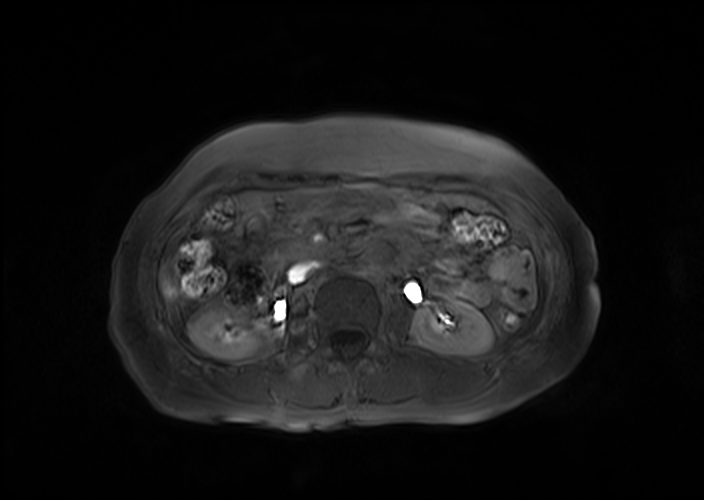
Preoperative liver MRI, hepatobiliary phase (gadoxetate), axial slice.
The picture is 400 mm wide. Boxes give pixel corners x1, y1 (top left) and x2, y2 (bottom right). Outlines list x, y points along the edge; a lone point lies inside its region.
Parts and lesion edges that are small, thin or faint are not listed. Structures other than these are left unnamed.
The right paraspinal musculature is seen at (300, 384). Left paraspinal musculature: (403, 378).